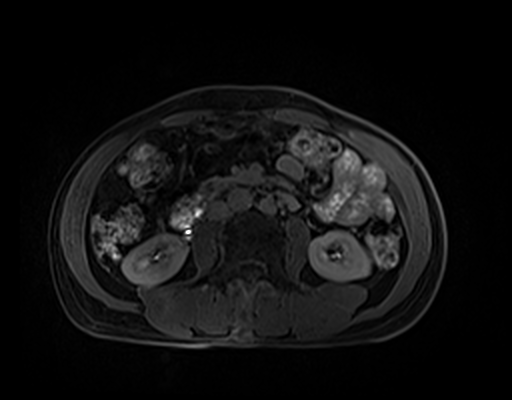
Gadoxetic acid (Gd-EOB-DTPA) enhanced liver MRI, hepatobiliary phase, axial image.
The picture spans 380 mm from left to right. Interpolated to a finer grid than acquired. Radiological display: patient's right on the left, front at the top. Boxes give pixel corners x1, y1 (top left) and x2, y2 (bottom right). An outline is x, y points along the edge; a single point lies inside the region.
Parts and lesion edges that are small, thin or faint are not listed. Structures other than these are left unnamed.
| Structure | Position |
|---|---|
| right paraspinal muscle group | x1=146 y1=286 x2=239 y2=337 |
| left paraspinal muscle group | x1=256 y1=292 x2=355 y2=339 |